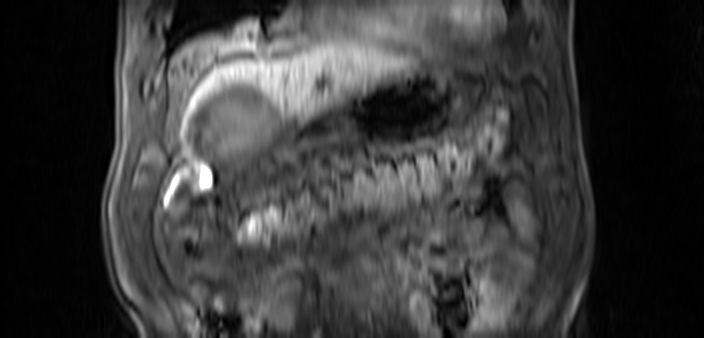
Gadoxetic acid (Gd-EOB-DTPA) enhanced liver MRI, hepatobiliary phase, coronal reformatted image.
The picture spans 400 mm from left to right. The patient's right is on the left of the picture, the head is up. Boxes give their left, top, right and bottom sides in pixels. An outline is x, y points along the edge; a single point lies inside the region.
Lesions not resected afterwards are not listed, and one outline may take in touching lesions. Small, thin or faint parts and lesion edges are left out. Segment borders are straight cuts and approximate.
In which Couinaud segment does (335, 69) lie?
Segment II (left lateral section, superior).
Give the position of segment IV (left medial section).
Outline (304, 48) (309, 48) (305, 77) (283, 117) (283, 135) (276, 152) (265, 152) (256, 163) (186, 157) (184, 117) (207, 74) (221, 63) (236, 63) (239, 58) (288, 58).
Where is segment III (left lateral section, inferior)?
Outline (293, 100) (334, 100) (335, 104) (325, 105) (318, 115) (291, 115) (288, 107).
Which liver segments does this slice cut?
Segments II, III and IV.
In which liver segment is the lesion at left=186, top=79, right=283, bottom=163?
Segment IV.
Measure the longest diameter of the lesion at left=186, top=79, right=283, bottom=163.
About 59 mm.
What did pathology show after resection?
Hepatocellular carcinoma.